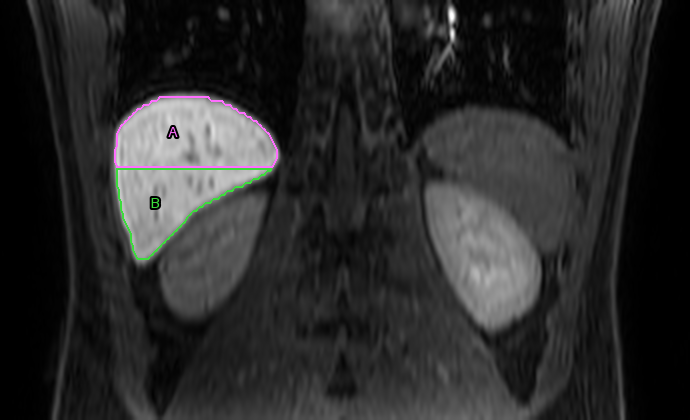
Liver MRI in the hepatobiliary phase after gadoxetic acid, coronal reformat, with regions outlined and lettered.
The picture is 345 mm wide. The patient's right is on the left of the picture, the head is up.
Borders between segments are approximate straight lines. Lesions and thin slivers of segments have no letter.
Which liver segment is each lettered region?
A: segment VII
B: segment VI